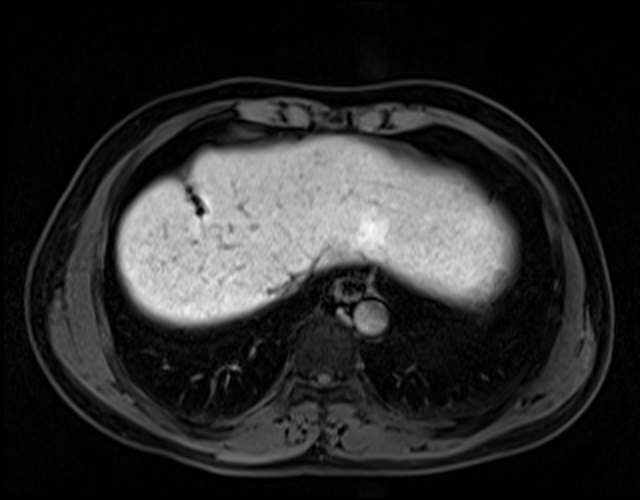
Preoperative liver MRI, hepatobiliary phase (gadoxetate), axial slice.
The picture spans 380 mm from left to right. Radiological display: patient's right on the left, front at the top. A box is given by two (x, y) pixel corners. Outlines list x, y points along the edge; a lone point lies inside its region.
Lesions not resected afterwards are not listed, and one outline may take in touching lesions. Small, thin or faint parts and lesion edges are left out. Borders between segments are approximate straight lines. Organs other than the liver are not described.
{"S2": "(432, 227)", "S4": "(276, 197)", "S7": "(188, 296)", "S8": "(169, 225)", "liver lesion": "(492, 268)-(507, 287); in S2; measuring 13 mm on this slice; darker than the surrounding parenchyma"}